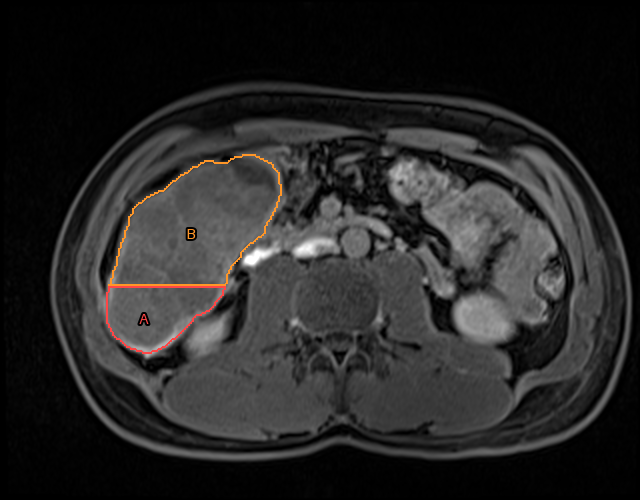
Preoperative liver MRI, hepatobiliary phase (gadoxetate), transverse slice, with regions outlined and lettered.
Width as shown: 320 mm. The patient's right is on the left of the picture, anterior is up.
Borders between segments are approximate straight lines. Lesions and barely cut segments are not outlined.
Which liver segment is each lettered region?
A: S6
B: S5